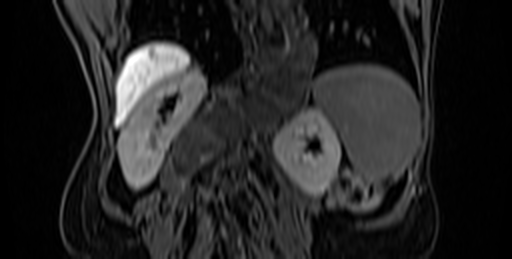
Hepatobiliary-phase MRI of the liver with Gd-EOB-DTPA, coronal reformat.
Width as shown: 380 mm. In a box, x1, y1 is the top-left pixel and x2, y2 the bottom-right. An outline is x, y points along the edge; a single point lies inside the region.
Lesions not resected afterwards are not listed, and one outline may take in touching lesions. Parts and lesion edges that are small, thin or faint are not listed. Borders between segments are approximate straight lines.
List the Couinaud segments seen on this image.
Segments VI and VII.
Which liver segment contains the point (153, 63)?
Segment VII.